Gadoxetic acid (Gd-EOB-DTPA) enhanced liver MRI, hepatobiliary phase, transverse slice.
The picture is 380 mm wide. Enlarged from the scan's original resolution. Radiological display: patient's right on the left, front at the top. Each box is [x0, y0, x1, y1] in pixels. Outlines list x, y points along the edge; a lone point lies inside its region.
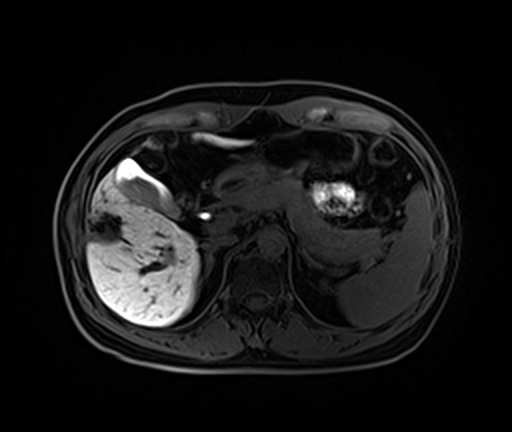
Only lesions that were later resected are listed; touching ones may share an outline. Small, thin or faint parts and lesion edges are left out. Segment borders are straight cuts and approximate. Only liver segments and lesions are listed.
Segment III is seen at outline 198,134 213,134 214,136 219,136 220,138 231,138 232,140 247,140 249,143 246,143 245,145 232,145 231,147 226,147 225,145 218,145 213,141 208,141 203,137 198,137. Segment V lies at outline 108,174 113,176 118,190 139,202 140,206 151,208 165,216 180,230 189,234 197,253 88,265 86,218 94,192. Segment VI lies at outline 186,254 197,254 193,297 181,315 165,325 142,325 126,319 104,303 90,275 90,266 96,264. The lesion lies at outline 102,212 109,212 121,218 121,237 115,243 98,243 88,237 86,218 93,220, lying in segment V, 30 mm across on this slice, hypointense relative to the liver.